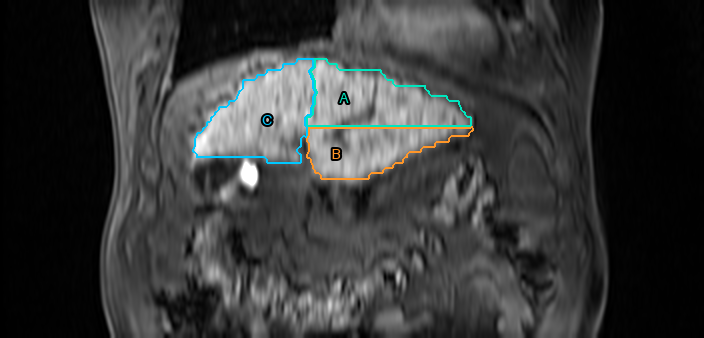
Gadoxetic acid (Gd-EOB-DTPA) enhanced liver MRI, hepatobiliary phase, coronal reformat, with lettered outlines.
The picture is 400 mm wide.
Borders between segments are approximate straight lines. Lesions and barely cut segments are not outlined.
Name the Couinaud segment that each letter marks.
A: segment II
B: segment III
C: segment IV